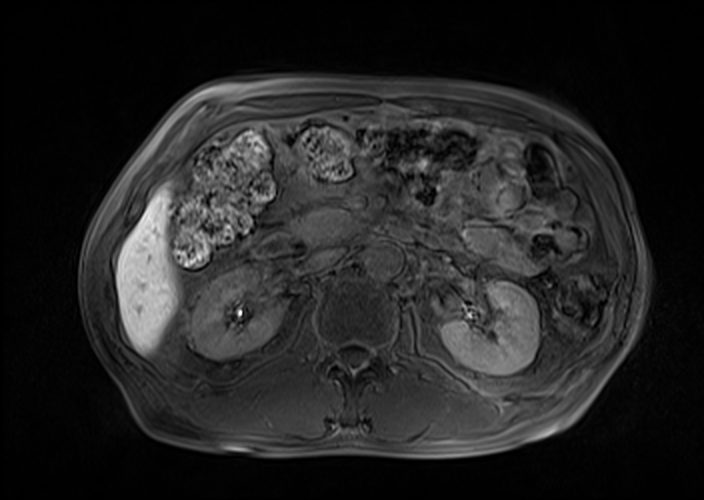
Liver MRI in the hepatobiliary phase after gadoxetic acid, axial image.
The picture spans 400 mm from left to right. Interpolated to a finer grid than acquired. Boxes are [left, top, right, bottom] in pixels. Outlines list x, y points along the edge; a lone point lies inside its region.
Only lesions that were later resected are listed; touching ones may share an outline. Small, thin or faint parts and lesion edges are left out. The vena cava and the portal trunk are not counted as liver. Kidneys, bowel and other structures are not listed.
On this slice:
- Liver: outline 158,188 169,188 165,247 167,267 177,292 177,309 153,351 140,353 130,341 122,321 116,268 124,242 140,223
- Right back muscle group (paraspinal): outline 290,370 309,370 316,380 323,378 339,386 339,411 335,417 323,420 323,433 319,435 232,433 227,427 206,423 198,411 198,400 204,396 249,392
- Left back muscle group (paraspinal): outline 408,372 419,374 422,380 429,380 434,386 487,398 499,412 495,427 473,437 416,435 403,441 376,437 374,422 360,413 360,398 368,384 378,380 387,382
No lesion that was later resected is cut by this slice.